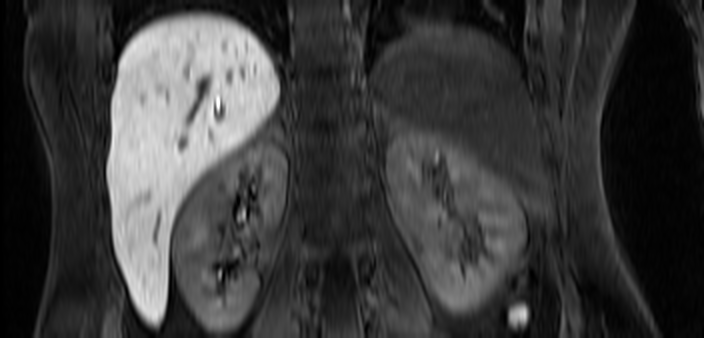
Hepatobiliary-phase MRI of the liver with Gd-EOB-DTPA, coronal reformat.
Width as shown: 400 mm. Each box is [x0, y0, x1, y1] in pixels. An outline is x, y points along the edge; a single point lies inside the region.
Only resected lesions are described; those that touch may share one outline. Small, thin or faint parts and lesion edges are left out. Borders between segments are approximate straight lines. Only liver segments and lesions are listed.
Segment 6 occupies outline 112,127 255,127 230,152 217,157 205,168 179,202 169,233 167,294 163,315 158,321 147,321 138,310 114,246 108,183. Segment 7 occupies outline 184,11 209,11 211,16 226,16 229,21 236,21 238,26 244,26 251,33 267,54 279,93 269,114 258,126 112,126 112,101 126,48 153,21 182,16.
No lesion that was later resected is cut by this slice.